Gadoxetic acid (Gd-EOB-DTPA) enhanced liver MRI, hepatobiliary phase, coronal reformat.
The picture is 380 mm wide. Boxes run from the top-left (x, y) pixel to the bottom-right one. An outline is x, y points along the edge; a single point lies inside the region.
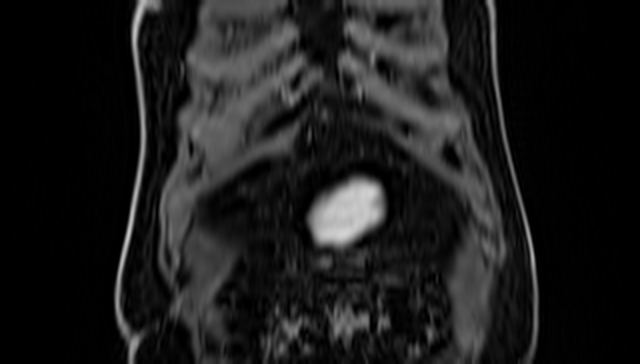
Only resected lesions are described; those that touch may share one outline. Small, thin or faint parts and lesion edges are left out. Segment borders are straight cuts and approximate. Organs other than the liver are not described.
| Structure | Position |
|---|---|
| S3 | outline 351,182 372,182 379,188 383,208 379,221 367,226 350,242 319,242 310,226 310,213 323,197 330,197 339,187 348,187 |
This slice passes through no resected lesion.